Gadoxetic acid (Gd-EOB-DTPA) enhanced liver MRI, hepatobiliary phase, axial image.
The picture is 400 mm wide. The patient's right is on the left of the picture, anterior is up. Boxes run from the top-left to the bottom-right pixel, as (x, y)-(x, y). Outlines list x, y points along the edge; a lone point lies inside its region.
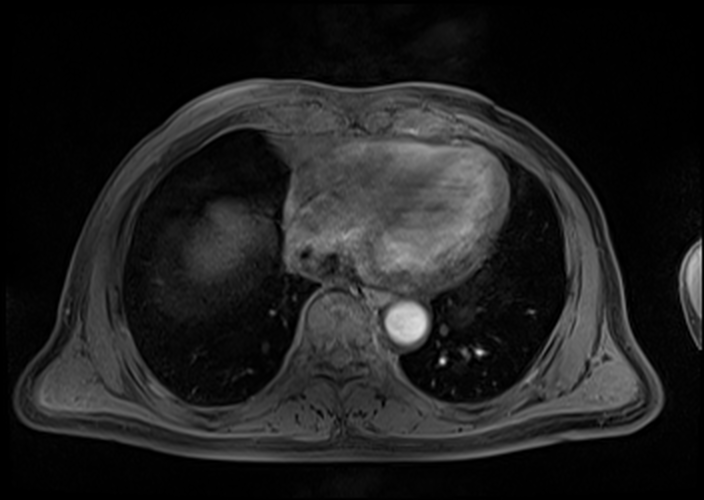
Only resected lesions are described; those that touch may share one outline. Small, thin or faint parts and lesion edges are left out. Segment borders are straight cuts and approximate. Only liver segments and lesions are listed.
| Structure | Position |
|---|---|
| Couinaud segment VIII | (214, 254) |
No resected lesion lies on this slice.